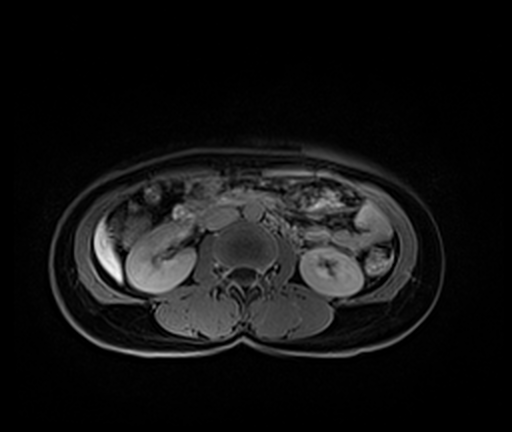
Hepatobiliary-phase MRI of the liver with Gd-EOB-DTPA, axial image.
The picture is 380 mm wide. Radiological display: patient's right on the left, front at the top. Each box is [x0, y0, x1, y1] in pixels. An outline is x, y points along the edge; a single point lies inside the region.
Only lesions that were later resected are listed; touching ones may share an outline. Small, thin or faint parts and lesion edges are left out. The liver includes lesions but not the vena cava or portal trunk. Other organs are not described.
Liver: outline 100,224 103,224 103,231 105,232 105,241 107,242 107,245 111,248 111,251 113,252 113,257 117,260 117,263 119,264 119,271 121,272 121,279 116,279 102,265 102,262 100,261 98,254 96,253 96,246 94,245 94,238 96,237 96,230 98,229 98,226. The right paraspinal muscle group (erector spinae) occupies [156, 292, 239, 337]. Left paraspinal muscle group (erector spinae): [250, 294, 335, 337].